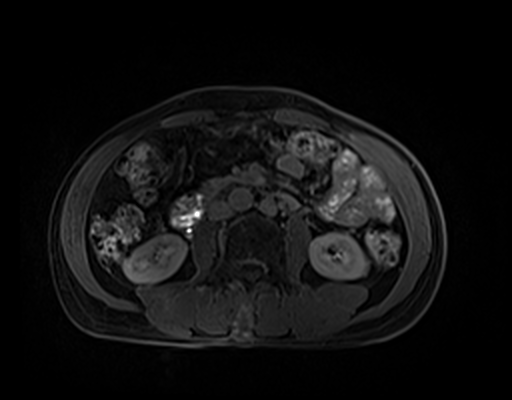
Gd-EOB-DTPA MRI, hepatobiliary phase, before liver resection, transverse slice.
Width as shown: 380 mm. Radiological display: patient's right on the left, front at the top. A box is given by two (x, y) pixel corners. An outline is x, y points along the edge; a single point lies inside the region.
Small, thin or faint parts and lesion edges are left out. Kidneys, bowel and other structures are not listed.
Findings:
- Right paraspinal muscle group: (148, 286)-(239, 337)
- Left paraspinal muscle group: (256, 292)-(351, 337)